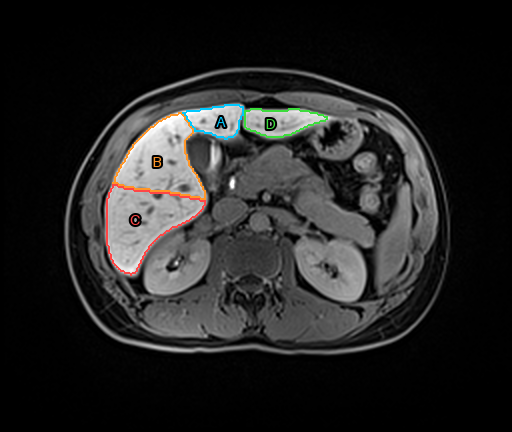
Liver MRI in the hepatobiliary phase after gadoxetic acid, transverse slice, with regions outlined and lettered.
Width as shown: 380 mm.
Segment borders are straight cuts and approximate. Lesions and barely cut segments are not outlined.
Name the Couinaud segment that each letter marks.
A: segment 4
B: segment 5
C: segment 6
D: segment 3